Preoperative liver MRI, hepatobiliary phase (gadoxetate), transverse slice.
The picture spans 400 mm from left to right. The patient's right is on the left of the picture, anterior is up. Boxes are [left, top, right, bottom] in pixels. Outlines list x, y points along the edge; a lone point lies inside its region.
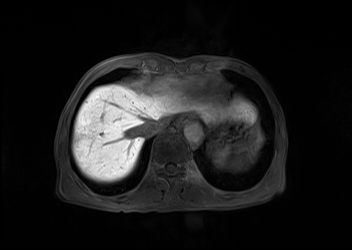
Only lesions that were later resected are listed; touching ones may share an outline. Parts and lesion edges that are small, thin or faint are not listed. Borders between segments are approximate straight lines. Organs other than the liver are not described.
Segment II occupies outline 164,94 178,94 198,104 212,104 220,107 227,107 239,99 252,105 258,115 251,124 248,124 231,116 204,120 193,109 188,109 157,119 157,97. Segment IV occupies outline 110,84 130,87 139,93 156,97 155,119 148,117 144,120 141,120 96,89 97,87. Segment VII occupies outline 138,133 141,133 143,139 135,160 130,169 120,177 114,179 92,178 87,176 76,163 73,153 73,145. Segment VIII: outline 93,89 95,89 142,121 140,132 73,144 74,121 82,102.